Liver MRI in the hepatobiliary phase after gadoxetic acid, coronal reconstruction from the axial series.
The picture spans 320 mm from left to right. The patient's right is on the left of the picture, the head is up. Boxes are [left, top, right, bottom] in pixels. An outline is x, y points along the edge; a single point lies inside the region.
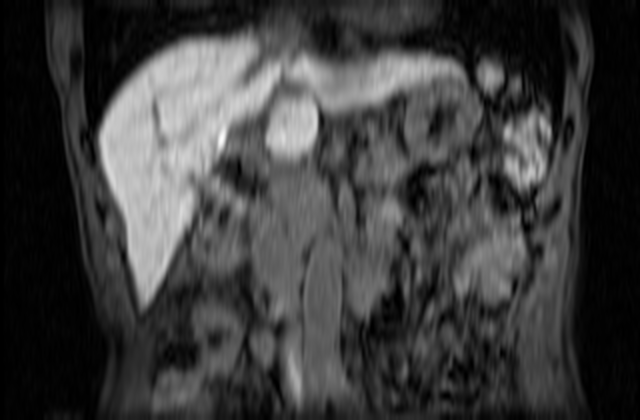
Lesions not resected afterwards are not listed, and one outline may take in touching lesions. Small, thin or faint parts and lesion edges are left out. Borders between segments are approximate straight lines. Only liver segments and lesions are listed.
Segment I lies at outline 278,84 290,84 303,98 312,98 317,112 317,145 310,153 301,153 298,160 275,160 266,145 266,106. Segment II: [276, 49, 463, 111]. Segment IV lies at outline 247,42 255,43 259,56 275,57 277,89 267,99 267,131 261,134 261,145 227,147 226,140 230,138 228,120 238,110 236,99 244,71 248,68. Segment V occupies outline 100,140 225,140 227,152 221,153 218,160 209,160 199,180 193,183 197,201 191,222 173,246 167,271 161,274 146,307 141,307 138,299 128,257 126,225 110,187. Segment VIII lies at [98, 35, 247, 139].